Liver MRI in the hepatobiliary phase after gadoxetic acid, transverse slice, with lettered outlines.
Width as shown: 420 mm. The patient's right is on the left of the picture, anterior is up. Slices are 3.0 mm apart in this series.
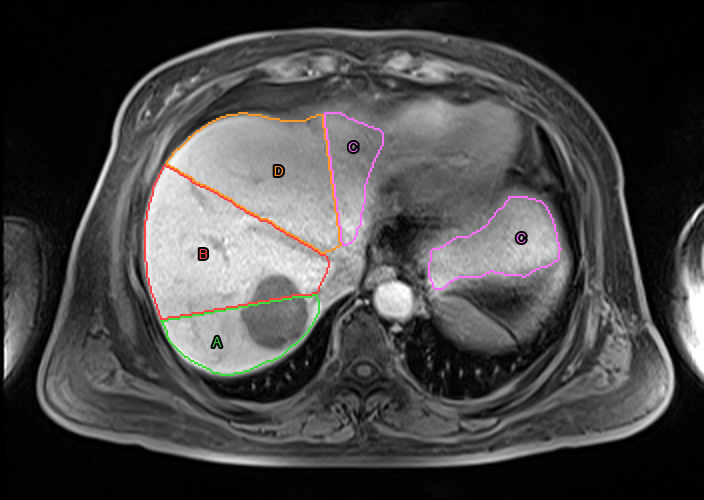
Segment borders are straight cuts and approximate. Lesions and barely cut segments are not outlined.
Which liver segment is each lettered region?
A: S7
B: S8
C: S2
D: S4